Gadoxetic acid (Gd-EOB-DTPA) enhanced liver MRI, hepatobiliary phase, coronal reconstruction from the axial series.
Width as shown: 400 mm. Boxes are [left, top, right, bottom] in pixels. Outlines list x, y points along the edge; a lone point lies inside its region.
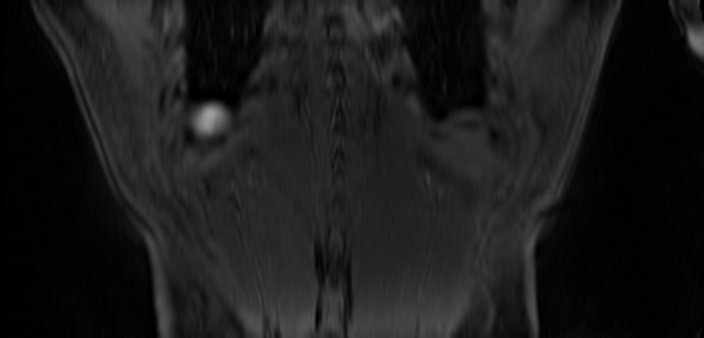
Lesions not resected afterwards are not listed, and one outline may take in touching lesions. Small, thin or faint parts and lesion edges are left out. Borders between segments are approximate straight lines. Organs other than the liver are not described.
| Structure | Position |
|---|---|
| S7 | (205, 119) |
This slice passes through no resected lesion.